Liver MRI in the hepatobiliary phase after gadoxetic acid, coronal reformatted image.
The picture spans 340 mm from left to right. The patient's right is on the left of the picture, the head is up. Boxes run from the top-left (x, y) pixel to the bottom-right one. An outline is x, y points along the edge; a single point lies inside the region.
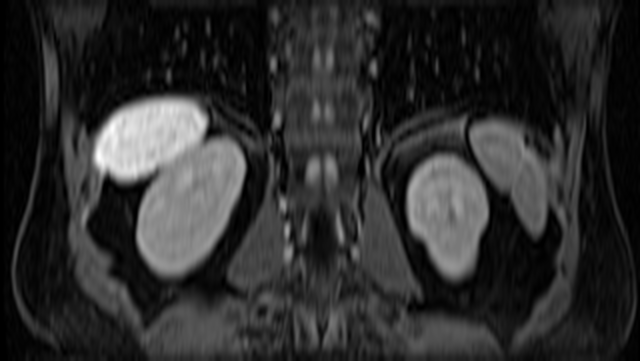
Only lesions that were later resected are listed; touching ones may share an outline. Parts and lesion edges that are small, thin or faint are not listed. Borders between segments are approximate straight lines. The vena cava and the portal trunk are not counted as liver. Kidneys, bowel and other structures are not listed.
{"liver": "outline 165,96 178,96 181,102 195,102 199,108 205,128 197,145 183,151 180,157 173,157 170,163 161,163 148,174 139,174 137,179 118,179 108,168 99,168 96,148 114,114 120,113 123,107 132,107 134,102 162,102", "spleen": "outline 479,130 506,130 537,165 541,176 537,184 545,187 541,198 545,207 536,230 522,218 512,187 501,185 486,173 474,139"}
No lesion that was later resected is cut by this slice.